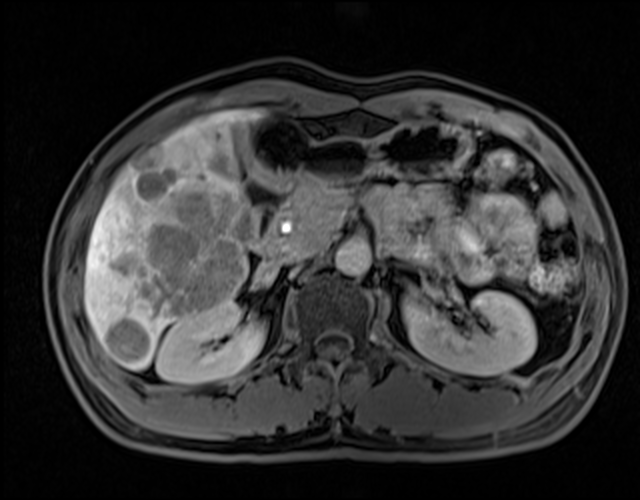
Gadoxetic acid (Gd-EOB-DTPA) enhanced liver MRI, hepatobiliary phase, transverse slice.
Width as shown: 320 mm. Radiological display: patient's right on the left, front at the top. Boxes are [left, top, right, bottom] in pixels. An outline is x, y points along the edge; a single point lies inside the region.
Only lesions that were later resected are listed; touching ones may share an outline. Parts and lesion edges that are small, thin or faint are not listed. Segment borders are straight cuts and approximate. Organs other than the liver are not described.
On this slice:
- Segment V: outline 218,114 225,114 229,120 229,143 241,168 239,181 257,224 257,233 247,246 249,273 245,281 86,283 96,220 126,164 166,134
- Segment VI: outline 170,282 243,283 229,301 195,315 182,315 162,327 145,365 128,367 114,359 90,321 86,284
- Hepatic lesion: outline 202,126 223,130 241,168 253,210 247,275 225,301 154,331 145,357 120,361 86,307 88,274 98,267 94,242 110,237 102,220 128,162 154,142; in segment V, extending into segment VI; measuring 127 mm on this slice